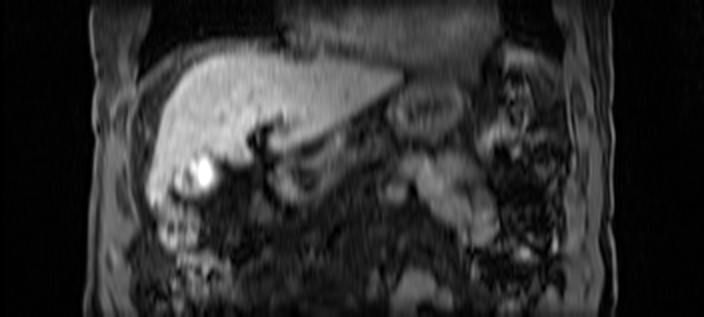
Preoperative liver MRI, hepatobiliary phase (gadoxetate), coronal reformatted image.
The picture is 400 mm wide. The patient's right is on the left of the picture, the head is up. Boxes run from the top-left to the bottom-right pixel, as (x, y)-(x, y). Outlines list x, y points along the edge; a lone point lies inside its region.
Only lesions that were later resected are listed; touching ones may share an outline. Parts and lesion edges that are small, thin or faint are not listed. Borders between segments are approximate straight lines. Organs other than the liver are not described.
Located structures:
- Segment II (left lateral section, superior): (345, 86)
- Segment III (left lateral section, inferior): (302, 124)
- Segment IV (left medial section): (216, 105)
- Segment V (right anterior section, inferior): (165, 161)